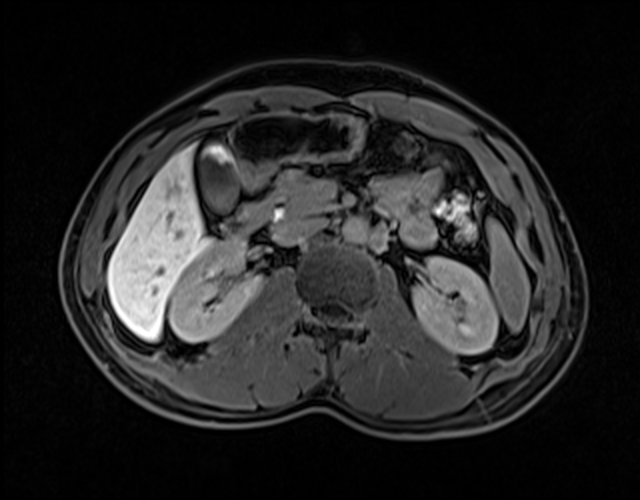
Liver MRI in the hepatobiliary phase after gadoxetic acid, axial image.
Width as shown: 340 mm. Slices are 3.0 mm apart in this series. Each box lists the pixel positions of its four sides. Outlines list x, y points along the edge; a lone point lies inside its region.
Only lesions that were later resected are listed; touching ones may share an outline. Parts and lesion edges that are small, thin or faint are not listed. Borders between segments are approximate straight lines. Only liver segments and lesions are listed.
Segment V: (168, 214). Segment VI is seen at (140, 277).
No lesion that was later resected is cut by this slice.